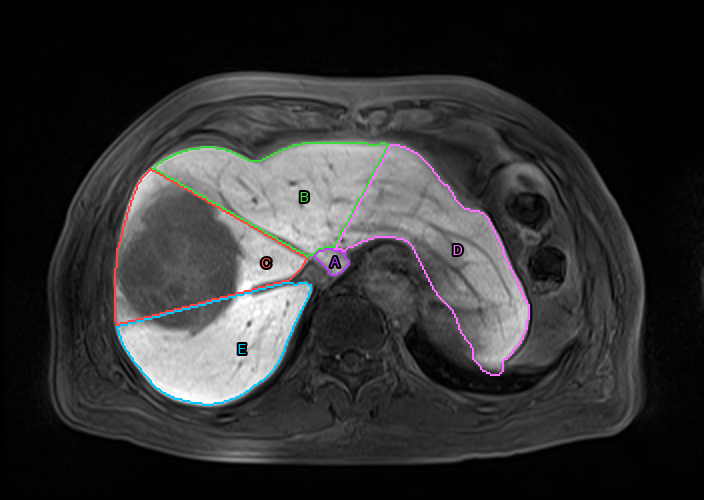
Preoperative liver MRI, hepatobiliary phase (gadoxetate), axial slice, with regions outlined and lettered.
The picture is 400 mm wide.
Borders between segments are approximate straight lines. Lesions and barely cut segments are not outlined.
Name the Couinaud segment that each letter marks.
A: segment 1
B: segment 4
C: segment 8
D: segment 2
E: segment 7